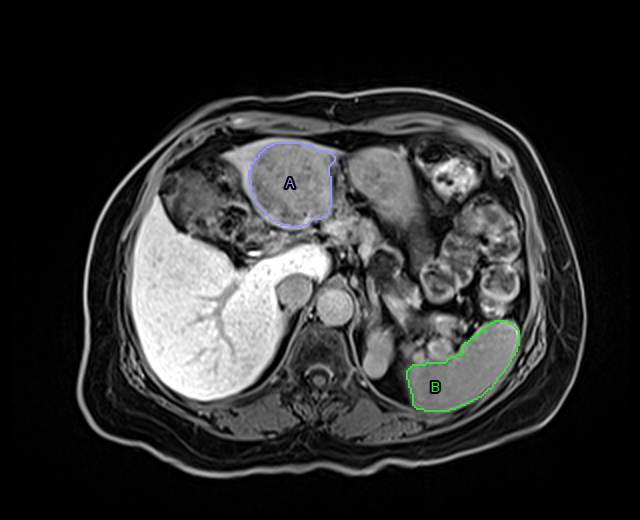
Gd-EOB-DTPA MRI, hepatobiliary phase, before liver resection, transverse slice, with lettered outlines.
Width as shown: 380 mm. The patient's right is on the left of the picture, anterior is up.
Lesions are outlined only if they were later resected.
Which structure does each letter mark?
A: liver lesion (later resected)
B: spleen